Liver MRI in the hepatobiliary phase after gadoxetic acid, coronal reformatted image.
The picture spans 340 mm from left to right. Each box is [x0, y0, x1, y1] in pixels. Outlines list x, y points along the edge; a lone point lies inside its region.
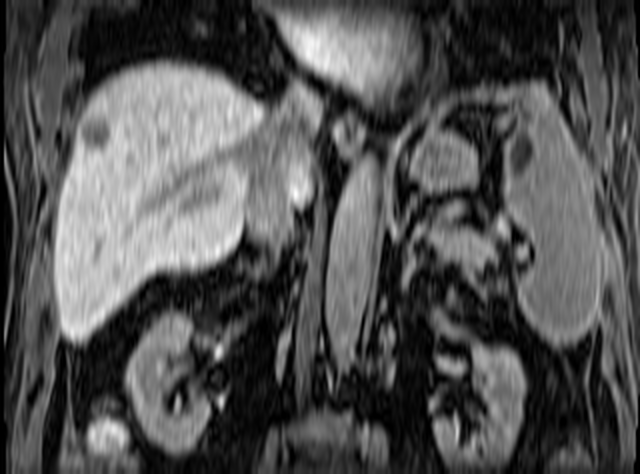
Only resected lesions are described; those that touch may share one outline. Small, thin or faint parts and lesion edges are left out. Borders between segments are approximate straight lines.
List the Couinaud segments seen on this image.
Segments I, V, VI and VIII.
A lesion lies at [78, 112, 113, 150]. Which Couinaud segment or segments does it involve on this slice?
Segment VIII.
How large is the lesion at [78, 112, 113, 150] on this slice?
About 23 mm.
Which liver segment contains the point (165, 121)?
Segment VIII (right anterior section, superior).
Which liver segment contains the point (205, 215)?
Segment V (right anterior section, inferior).
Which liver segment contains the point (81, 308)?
Segment VI (right posterior section, inferior).
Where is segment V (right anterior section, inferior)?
Outline 66,178 249,178 249,189 237,241 222,262 210,269 179,269 176,275 145,275 141,288 108,315 88,268 88,251 114,250 131,230 170,225 160,222 164,210 60,210.